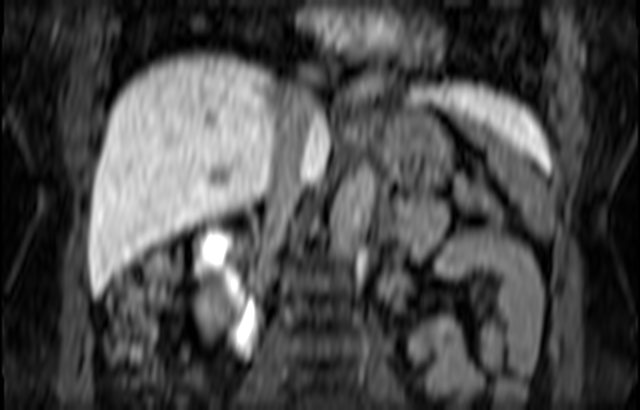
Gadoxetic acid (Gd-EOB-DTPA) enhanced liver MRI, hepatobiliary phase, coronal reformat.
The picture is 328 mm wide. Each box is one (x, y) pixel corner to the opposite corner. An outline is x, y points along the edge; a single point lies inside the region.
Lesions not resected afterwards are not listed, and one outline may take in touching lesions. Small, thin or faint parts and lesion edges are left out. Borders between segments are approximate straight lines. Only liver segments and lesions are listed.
Segment I lies at outline 315,109 325,110 331,155 321,182 303,183 300,176 300,165 304,162 302,151. Segment II is seen at outline 421,89 484,89 487,96 518,96 539,117 549,156 531,157 528,149 495,136 472,115 451,115 448,108 427,108 424,101 408,100. Segment V: outline 99,157 270,157 271,162 269,170 259,172 259,190 250,204 243,204 240,211 221,211 218,218 179,224 162,245 137,252 126,265 115,265 101,299 93,300 88,233. Segment VIII lies at outline 167,55 242,55 245,62 256,62 257,67 251,73 266,75 263,87 270,89 283,104 275,124 277,141 272,157 100,156 102,131 128,76 135,68 146,68 149,62 164,62.
No lesion that was later resected is cut by this slice.